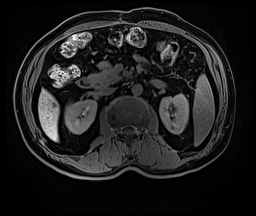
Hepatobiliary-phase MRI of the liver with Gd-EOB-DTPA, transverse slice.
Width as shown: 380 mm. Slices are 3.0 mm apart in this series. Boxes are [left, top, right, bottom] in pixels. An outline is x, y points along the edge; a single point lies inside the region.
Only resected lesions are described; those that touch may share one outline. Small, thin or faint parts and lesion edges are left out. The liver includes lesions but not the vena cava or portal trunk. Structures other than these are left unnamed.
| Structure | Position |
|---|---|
| liver | outline 42,89 45,90 52,96 58,106 56,121 57,140 53,140 46,134 40,122 38,103 |
| spleen | outline 202,74 204,74 206,76 207,84 211,91 212,100 214,105 214,115 205,135 198,144 196,144 194,142 194,106 197,91 197,84 |
| right paraspinal muscle group (erector spinae) | outline 117,141 124,143 126,147 124,155 121,158 117,165 113,165 111,168 108,169 91,170 77,164 77,161 81,157 83,157 94,151 97,151 103,144 |
| left paraspinal muscle group (erector spinae) | outline 146,135 150,136 155,142 166,149 170,150 171,152 178,156 178,161 173,167 155,168 152,166 148,166 147,164 140,163 139,159 132,149 132,144 136,141 143,140 |
No resected lesion lies on this slice.